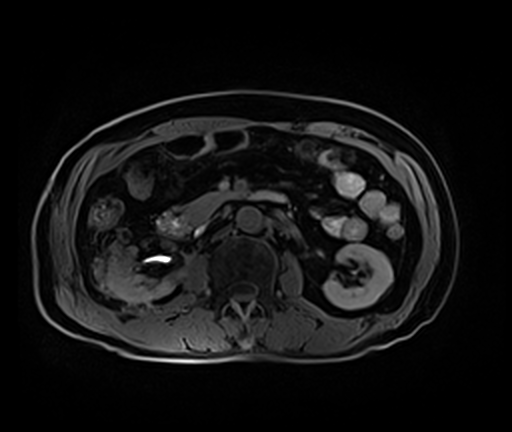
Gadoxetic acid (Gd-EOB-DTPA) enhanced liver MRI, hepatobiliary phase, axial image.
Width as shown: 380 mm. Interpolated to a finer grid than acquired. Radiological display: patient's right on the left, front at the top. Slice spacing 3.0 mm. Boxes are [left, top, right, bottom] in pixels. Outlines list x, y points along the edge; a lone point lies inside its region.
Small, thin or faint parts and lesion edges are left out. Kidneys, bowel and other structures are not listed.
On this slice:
- Right paraspinal muscle group: [122, 308, 239, 351]
- Left paraspinal muscle group: [252, 306, 359, 351]